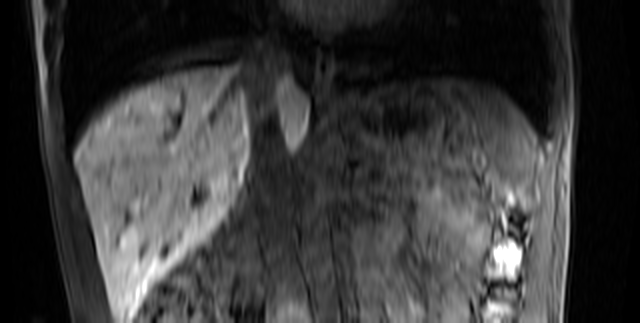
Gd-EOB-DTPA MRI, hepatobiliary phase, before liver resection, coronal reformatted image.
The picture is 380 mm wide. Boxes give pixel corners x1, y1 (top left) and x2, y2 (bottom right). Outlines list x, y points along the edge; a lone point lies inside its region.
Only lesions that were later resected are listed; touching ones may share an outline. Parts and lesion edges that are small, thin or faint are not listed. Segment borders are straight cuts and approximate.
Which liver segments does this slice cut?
Segments I, V, VI and VIII.
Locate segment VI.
Outline 103,257 128,257 129,258 129,261 131,263 131,271 129,273 129,281 127,283 127,286 123,289 122,292 108,292 108,289 106,286 106,278 104,276 104,268 102,266 102,258.
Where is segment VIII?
Outline 174,71 233,71 235,84 245,97 245,139 241,145 247,147 246,166 76,165 76,152 82,137 97,116 127,91 134,91 137,86 148,86 151,81 160,81 163,76 172,76.
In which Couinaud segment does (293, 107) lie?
Segment I.